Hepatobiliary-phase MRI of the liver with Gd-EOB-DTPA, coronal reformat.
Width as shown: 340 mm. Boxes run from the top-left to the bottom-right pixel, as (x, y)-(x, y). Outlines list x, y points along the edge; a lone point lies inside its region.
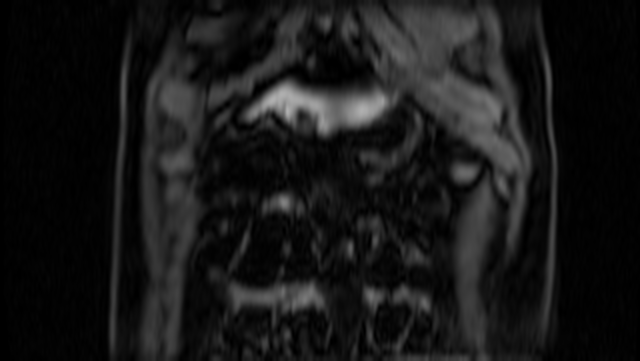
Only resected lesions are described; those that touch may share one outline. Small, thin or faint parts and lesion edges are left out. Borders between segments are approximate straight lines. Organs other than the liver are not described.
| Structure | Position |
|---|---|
| S2 | outline (310, 90) (326, 90) (329, 96) (388, 96) (385, 105) (393, 111) (372, 118) (284, 117) (302, 105) (302, 97) (308, 96) |
| S3 | outline (283, 118) (370, 118) (371, 122) (364, 129) (339, 129) (336, 134) (299, 134) (288, 123) (283, 123) |
| S4 | outline (287, 79) (298, 79) (301, 85) (309, 86) (309, 94) (301, 97) (300, 106) (285, 112) (282, 118) (274, 117) (272, 112) (244, 117) (252, 111) (246, 102) (260, 102) |
| lesion | (294, 107)-(321, 134); lying in S3, partly also S2; longest diameter 18 mm here; darker than the surrounding parenchyma |